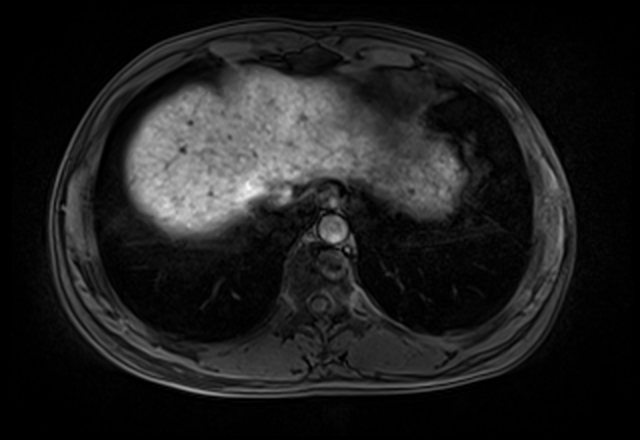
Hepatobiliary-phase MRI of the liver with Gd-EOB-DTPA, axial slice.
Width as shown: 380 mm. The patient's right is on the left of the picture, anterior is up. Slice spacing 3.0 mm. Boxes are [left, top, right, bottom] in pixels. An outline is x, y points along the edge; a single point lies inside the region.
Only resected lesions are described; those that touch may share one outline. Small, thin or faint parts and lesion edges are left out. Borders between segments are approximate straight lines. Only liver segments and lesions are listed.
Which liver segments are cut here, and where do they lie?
Segment 2 lies at (329, 136) and (438, 180). Segment 4: (257, 124). Segment 7 is seen at (178, 214). Segment 8 lies at (178, 150).
No lesion that was later resected is cut by this slice.